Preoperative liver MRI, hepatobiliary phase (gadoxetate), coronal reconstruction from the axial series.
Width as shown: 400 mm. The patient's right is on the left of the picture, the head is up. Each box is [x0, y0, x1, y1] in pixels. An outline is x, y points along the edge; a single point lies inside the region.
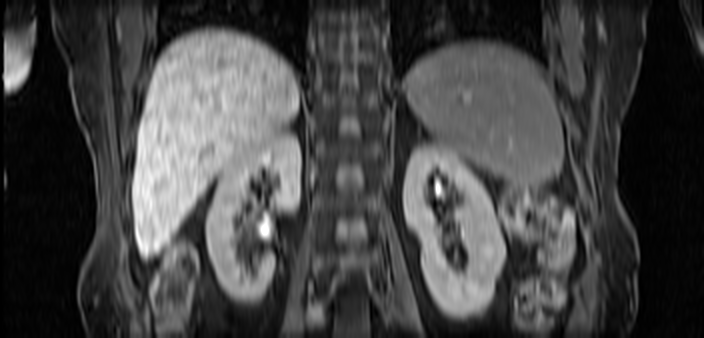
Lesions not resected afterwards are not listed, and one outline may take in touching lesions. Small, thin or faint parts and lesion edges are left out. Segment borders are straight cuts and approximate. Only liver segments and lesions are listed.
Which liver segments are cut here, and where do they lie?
Couinaud segment VI is seen at (177, 157). Couinaud segment VII lies at (214, 72).
No resected lesion lies on this slice.